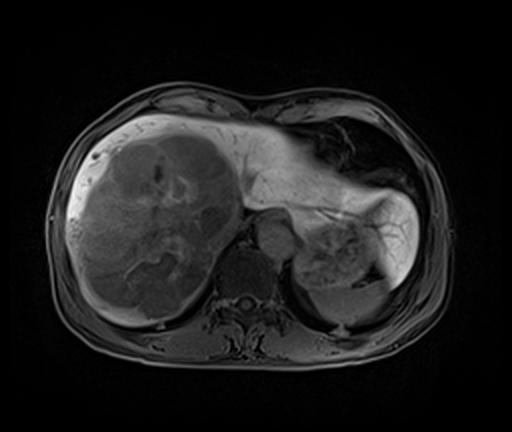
Liver MRI in the hepatobiliary phase after gadoxetic acid, axial slice.
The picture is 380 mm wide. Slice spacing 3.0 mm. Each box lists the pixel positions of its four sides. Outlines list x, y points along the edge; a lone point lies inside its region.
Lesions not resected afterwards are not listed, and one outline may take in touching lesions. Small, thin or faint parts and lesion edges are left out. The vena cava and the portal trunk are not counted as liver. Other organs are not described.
{"liver": "outline (150, 112) (267, 126) (368, 192) (399, 192) (413, 204) (417, 224) (417, 251) (407, 277) (388, 289) (388, 260) (369, 213) (332, 219) (300, 235) (287, 205) (244, 205) (211, 242) (211, 273) (183, 309) (153, 323) (122, 323) (104, 315) (88, 301) (76, 277) (66, 235) (66, 200) (92, 146) (112, 128)", "spleen": "left=310, top=282, right=387, bottom=323", "focal liver lesion": "left=78, top=132, right=239, bottom=319; measuring 148 mm on this slice; hypointense to the surrounding liver"}